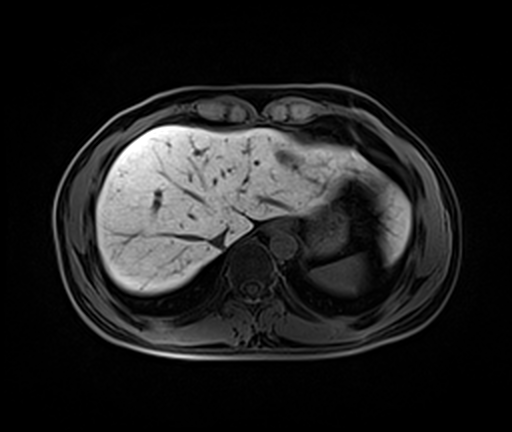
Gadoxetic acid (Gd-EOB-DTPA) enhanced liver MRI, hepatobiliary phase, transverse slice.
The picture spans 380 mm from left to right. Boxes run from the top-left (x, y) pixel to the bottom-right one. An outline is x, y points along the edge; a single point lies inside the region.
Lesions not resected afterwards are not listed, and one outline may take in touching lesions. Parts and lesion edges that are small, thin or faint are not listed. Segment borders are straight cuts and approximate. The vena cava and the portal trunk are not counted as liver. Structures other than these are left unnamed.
{"liver": "(96, 124) to (411, 293)", "spleen": "(312, 258) to (361, 289)", "liver lesion": "(274, 150) to (305, 169); located in Couinaud segment II; measuring 24 mm on this slice; hypointense relative to the liver"}